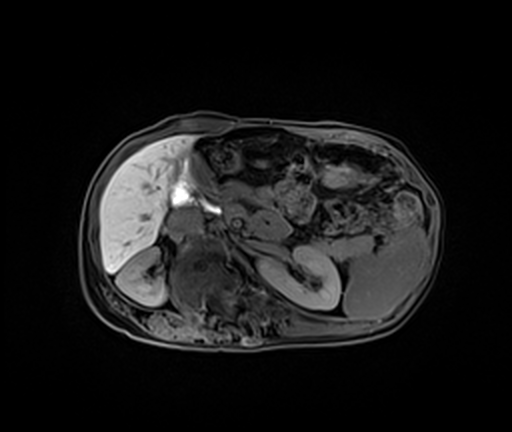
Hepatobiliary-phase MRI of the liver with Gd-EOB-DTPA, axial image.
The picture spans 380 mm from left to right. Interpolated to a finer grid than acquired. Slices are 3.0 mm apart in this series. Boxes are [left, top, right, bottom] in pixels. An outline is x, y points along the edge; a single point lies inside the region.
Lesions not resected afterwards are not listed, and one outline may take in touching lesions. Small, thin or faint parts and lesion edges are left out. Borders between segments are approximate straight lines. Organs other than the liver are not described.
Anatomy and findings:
- Segment 4: outline 176,136 193,136 193,141 191,142 191,145 189,147 182,149 174,141 174,138
- Segment 5: outline 168,138 173,138 181,151 173,160 173,169 167,184 165,209 161,221 158,221 112,187 110,180 128,158 146,146
- Segment 6: outline 108,184 159,222 153,243 136,251 113,273 104,267 100,247 100,208